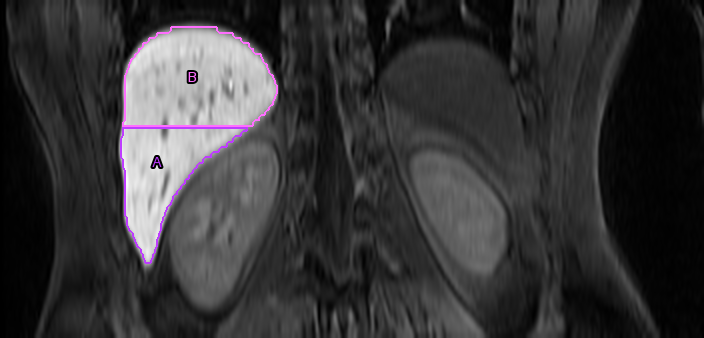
Gadoxetic acid (Gd-EOB-DTPA) enhanced liver MRI, hepatobiliary phase, coronal reformat, with regions outlined and lettered.
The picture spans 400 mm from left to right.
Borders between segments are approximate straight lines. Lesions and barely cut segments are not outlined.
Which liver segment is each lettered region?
A: segment VI
B: segment VII